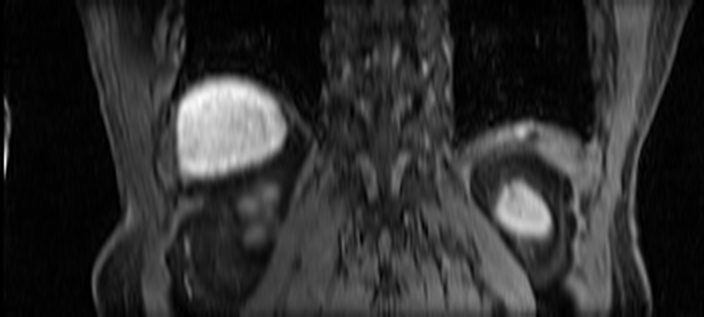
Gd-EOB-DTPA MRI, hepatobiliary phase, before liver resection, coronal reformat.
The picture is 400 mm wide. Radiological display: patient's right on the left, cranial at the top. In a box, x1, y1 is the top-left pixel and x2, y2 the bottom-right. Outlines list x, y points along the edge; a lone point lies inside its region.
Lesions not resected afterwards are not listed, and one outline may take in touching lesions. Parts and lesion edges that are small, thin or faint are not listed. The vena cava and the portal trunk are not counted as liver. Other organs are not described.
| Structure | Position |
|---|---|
| liver | x1=178 y1=79 x2=283 y2=173 |
| spleen | x1=540 y1=143 x2=571 y2=168 |